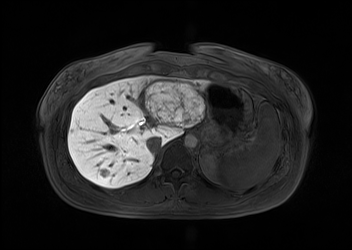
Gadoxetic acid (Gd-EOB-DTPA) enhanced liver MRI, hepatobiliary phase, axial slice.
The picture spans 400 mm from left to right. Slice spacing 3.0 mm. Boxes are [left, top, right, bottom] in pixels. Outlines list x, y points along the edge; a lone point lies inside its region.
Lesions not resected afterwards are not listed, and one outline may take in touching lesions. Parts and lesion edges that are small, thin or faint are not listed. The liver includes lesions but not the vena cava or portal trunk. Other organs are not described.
The liver occupies outline 152,75 209,80 210,83 198,91 205,101 204,119 194,126 184,127 182,134 163,145 161,145 160,136 149,136 145,146 153,155 153,163 149,173 142,179 116,188 104,187 89,180 73,163 68,149 68,131 75,105 91,89 123,78. The spleen is seen at outline 265,103 268,103 276,112 277,139 279,140 277,156 272,168 260,181 244,187 232,185 222,174 221,165 249,156 258,136 260,111. Lesion: outline 157,81 187,82 191,84 204,98 204,119 191,127 175,127 160,121 151,115 145,106 144,92 148,86, longest diameter 76 mm here.